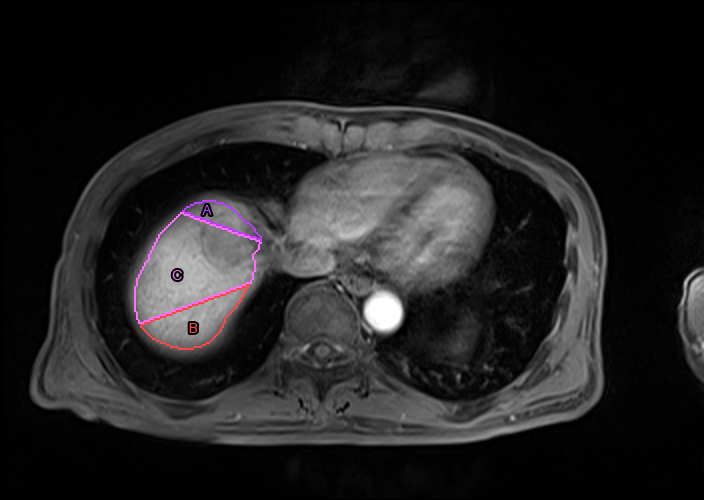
Gd-EOB-DTPA MRI, hepatobiliary phase, before liver resection, axial slice, with regions outlined and lettered.
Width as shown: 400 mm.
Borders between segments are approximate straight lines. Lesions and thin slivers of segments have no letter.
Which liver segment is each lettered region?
A: S4
B: S7
C: S8